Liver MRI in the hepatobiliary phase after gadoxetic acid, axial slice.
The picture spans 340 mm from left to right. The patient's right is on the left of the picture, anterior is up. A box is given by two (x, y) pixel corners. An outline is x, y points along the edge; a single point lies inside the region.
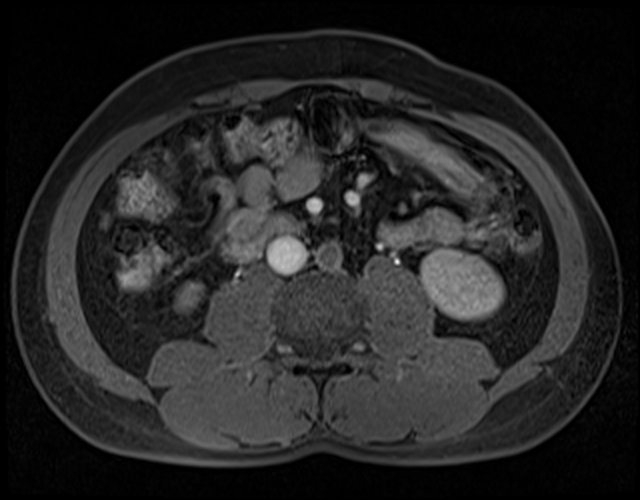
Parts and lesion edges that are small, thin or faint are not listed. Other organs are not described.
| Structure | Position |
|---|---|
| right paraspinal muscle group (erector spinae) | (162, 370)-(313, 445) |
| left paraspinal muscle group (erector spinae) | (328, 364)-(483, 439) |